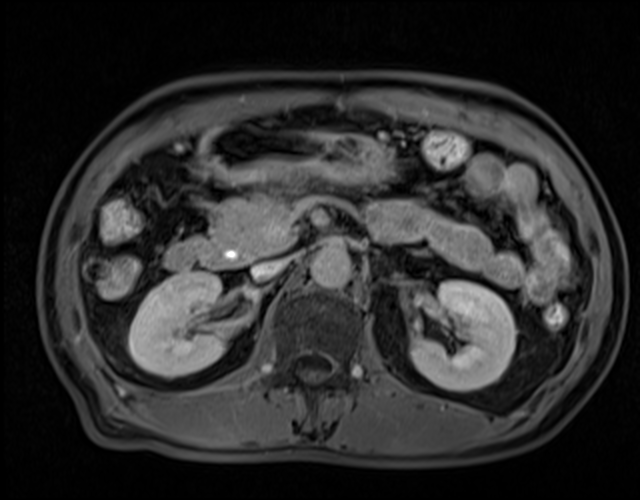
Gadoxetic acid (Gd-EOB-DTPA) enhanced liver MRI, hepatobiliary phase, transverse slice.
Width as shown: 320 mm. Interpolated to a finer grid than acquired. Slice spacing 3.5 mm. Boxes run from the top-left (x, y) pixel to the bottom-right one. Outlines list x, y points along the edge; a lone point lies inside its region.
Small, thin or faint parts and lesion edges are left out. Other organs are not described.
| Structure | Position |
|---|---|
| right paraspinal musculature | (134, 390) to (307, 445) |
| left paraspinal musculature | (320, 396) to (489, 453) |